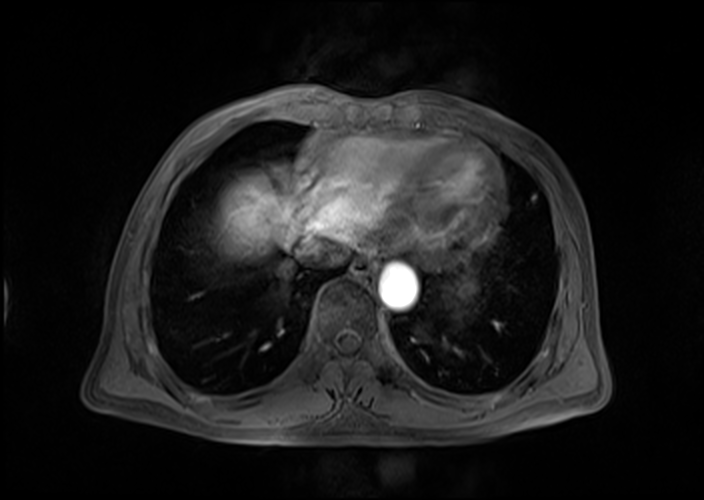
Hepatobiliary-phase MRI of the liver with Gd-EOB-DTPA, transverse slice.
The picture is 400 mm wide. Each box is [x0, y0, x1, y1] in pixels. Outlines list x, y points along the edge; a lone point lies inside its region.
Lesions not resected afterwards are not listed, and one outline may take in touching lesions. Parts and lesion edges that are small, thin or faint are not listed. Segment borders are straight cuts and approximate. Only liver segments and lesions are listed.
Segment VII lies at outline 208,246 211,246 212,248 225,248 226,250 237,250 238,252 261,254 261,257 252,259 251,261 224,261 223,259 218,259 210,251. Segment VIII: outline 246,168 265,168 277,174 295,192 303,208 303,229 299,239 284,243 267,255 212,247 206,243 208,216 220,188.
No lesion that was later resected is cut by this slice.